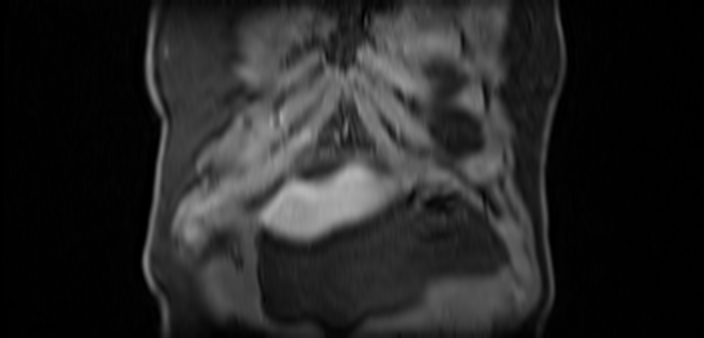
Gd-EOB-DTPA MRI, hepatobiliary phase, before liver resection, coronal reformatted image.
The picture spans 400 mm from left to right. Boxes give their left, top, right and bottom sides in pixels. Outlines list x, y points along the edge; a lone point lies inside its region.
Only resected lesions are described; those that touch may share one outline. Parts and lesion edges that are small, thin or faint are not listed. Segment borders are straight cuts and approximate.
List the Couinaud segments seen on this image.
Segment III.
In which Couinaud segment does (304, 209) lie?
Segment III.